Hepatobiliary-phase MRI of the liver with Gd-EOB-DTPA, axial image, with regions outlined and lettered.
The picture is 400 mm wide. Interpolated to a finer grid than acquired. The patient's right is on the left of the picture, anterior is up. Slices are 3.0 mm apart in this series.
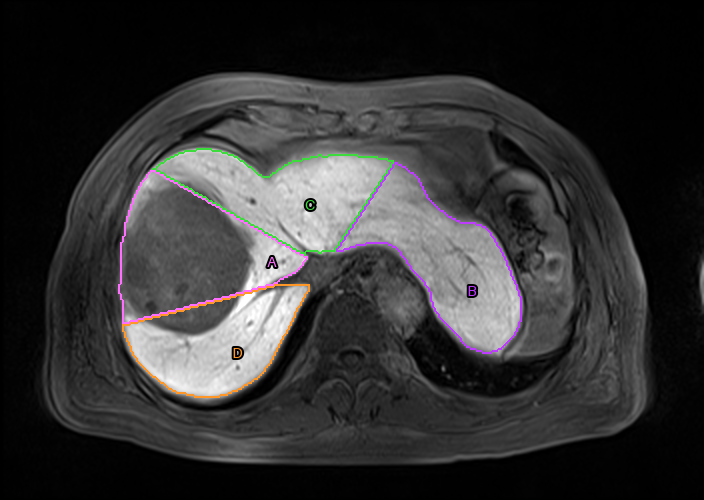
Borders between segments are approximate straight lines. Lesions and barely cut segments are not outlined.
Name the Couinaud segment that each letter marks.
A: S8
B: S2
C: S4
D: S7